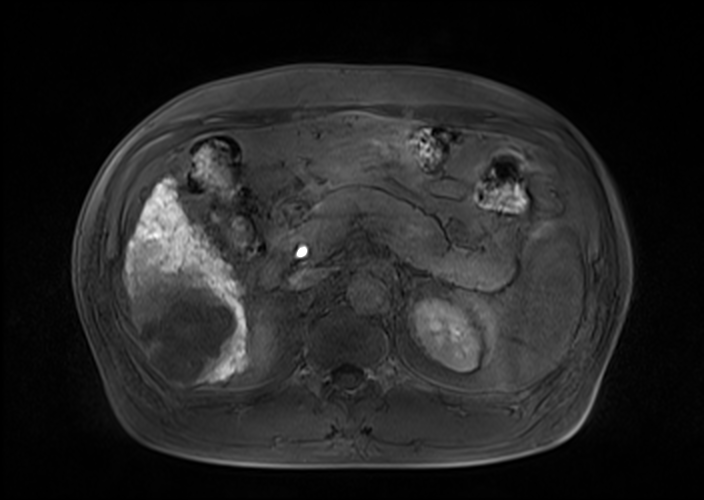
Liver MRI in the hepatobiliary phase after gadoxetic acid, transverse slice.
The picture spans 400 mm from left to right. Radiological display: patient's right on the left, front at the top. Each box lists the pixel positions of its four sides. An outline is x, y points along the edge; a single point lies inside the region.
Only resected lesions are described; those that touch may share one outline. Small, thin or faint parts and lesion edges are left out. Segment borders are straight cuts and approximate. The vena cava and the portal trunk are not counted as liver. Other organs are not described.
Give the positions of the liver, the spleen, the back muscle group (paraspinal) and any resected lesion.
The liver lies at outline (166, 174) (175, 180) (183, 213) (197, 226) (215, 255) (231, 266) (233, 277) (245, 286) (239, 301) (245, 310) (247, 363) (243, 369) (221, 381) (200, 379) (193, 383) (174, 383) (166, 379) (154, 367) (136, 321) (126, 267) (128, 246) (152, 190). The spleen occupies outline (550, 242) (567, 242) (575, 252) (575, 319) (565, 347) (561, 348) (551, 369) (526, 379) (520, 377) (518, 356) (522, 346) (526, 345) (522, 332) (526, 331) (528, 323) (530, 280) (534, 279) (536, 258). The right back muscle group (paraspinal) lies at (294, 416). The left back muscle group (paraspinal) occupies outline (396, 384) (421, 390) (436, 406) (460, 418) (470, 415) (470, 406) (501, 406) (517, 417) (499, 439) (477, 445) (428, 445) (421, 437) (411, 443) (396, 443) (376, 435) (376, 430) (358, 417) (368, 404) (387, 408) (388, 392). The hepatic lesion lies at outline (192, 284) (201, 284) (229, 302) (237, 316) (237, 329) (197, 381) (174, 383) (154, 367) (142, 337) (140, 316) (150, 294), located in S6, 59 mm across on this slice, darker than the surrounding parenchyma.